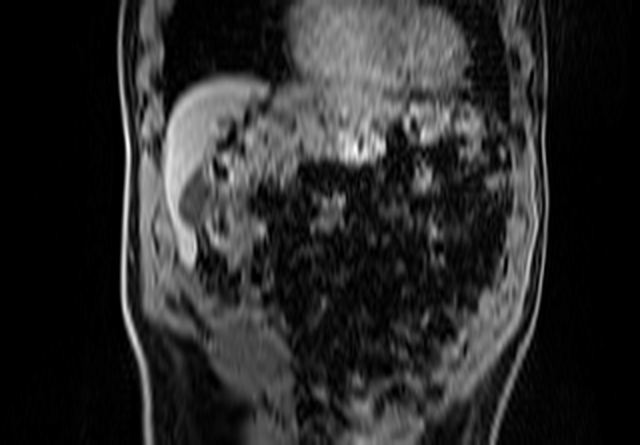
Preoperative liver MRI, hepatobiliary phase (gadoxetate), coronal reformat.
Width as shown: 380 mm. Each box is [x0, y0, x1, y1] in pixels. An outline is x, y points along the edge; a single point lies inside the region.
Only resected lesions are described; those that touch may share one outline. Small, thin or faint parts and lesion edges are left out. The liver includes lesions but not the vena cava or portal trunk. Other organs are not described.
The liver is seen at outline 219,71 258,76 267,94 256,105 249,105 219,137 213,160 197,166 185,178 177,211 183,226 193,228 197,249 195,266 187,272 166,195 164,158 168,142 160,137 172,102 195,81 216,76. The hepatic lesion lies at [246, 86, 263, 105], measuring 13 mm on this slice.